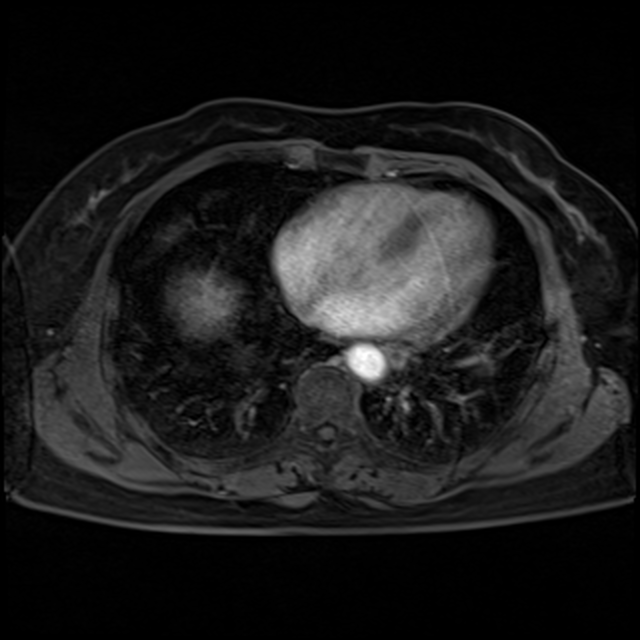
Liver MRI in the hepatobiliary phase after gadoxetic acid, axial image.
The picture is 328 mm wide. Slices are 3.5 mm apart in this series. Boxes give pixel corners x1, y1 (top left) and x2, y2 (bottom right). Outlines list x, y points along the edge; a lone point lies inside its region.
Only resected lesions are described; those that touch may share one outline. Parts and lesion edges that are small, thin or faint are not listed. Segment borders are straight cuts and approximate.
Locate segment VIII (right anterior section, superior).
Outline 194,270 211,270 225,276 237,298 231,323 207,335 182,329 170,309 170,294 176,280.
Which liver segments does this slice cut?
Segment VIII.
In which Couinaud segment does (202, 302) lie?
Segment VIII (right anterior section, superior).